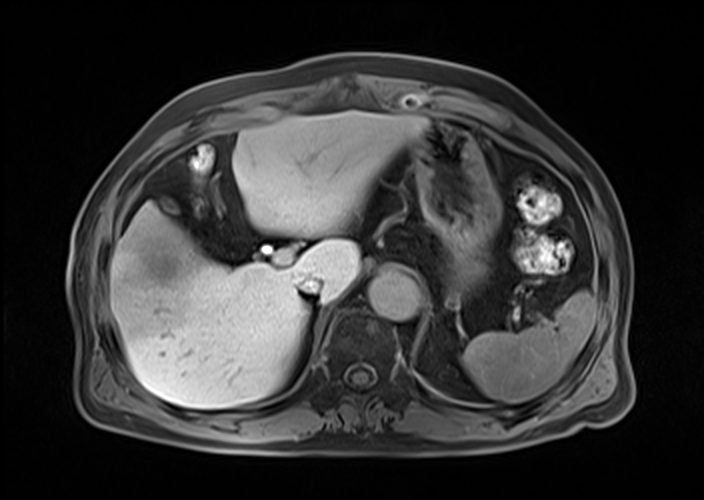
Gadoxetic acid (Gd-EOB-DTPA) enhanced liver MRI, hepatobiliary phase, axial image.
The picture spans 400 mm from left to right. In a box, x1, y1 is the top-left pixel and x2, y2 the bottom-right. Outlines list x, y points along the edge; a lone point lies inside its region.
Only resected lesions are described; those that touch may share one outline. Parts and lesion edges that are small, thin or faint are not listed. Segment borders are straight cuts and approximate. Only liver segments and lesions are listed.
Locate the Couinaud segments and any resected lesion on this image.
S1 is seen at (335, 261). S3: (303, 176). S5 is seen at (160, 286). S6: (230, 365). The lesion occupies x1=128 y1=230 x2=189 y2=291, lying in S5, 36 mm across on this slice.